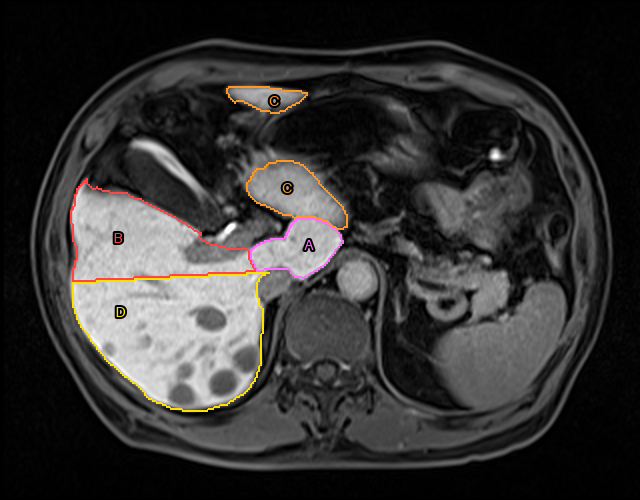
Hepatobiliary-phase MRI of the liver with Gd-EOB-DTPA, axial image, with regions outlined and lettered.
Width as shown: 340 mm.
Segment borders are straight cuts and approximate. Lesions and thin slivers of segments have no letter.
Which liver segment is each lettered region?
A: segment I (caudate lobe)
B: segment V (right anterior section, inferior)
C: segment III (left lateral section, inferior)
D: segment VI (right posterior section, inferior)